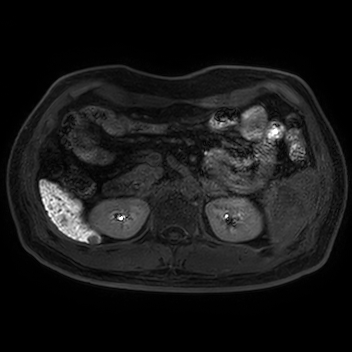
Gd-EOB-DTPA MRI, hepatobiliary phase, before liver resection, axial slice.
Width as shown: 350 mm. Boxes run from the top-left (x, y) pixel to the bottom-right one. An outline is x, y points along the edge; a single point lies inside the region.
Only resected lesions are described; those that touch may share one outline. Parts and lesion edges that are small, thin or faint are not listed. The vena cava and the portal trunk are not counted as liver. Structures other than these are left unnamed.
Findings:
- Liver: outline 39,180 48,180 57,184 78,202 82,219 94,232 98,233 100,243 91,244 76,241 70,238 56,224 50,217 48,210 43,208 38,184
- Spleen: outline 303,171 311,172 312,177 314,178 312,180 312,197 309,202 308,210 306,211 305,219 286,242 277,244 272,238 271,229 269,228 269,207 281,187 290,178
- Right paraspinal muscle group: outline 148,241 170,248 171,255 165,263 166,265 160,257 160,264 154,267 141,267 138,265 131,268 108,267 92,263 84,256 85,254 94,251 116,252 129,246 141,246
- Left paraspinal muscle group: outline 190,244 193,244 195,248 201,244 214,249 226,248 256,255 260,259 269,257 271,260 263,266 243,272 193,271 185,267 182,260 176,258 177,250
No resected lesion lies on this slice.